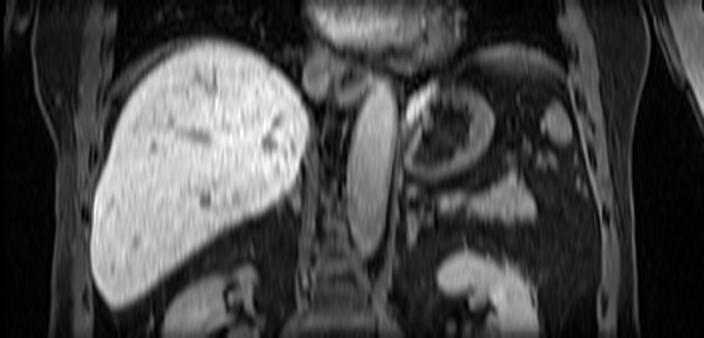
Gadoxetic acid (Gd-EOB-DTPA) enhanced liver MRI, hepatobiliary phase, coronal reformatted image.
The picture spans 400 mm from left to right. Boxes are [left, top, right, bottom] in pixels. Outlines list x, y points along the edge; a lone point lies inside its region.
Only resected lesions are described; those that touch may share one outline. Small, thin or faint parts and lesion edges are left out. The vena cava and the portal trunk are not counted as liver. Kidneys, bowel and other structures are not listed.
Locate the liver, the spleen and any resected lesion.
The liver lies at [88, 37, 311, 311] and [406, 85, 435, 120]. The spleen is seen at [548, 100, 569, 142].
This slice passes through no resected lesion.